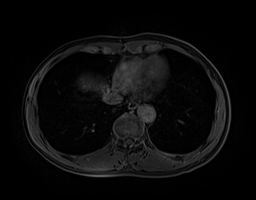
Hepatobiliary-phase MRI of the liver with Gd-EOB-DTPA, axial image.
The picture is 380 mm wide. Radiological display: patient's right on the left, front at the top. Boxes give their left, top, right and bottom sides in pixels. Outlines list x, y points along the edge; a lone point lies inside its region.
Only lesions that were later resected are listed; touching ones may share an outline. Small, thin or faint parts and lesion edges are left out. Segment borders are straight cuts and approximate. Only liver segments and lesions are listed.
Segment VIII (right anterior section, superior) lies at (87, 84).